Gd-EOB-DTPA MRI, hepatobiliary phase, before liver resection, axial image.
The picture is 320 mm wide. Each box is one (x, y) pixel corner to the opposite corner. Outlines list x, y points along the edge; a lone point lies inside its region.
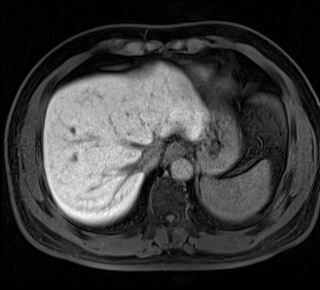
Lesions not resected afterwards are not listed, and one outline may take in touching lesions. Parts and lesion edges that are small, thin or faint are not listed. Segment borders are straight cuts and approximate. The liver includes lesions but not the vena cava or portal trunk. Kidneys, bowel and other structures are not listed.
The liver lies at (44, 63) to (208, 221). The spleen is seen at (200, 161) to (270, 217).